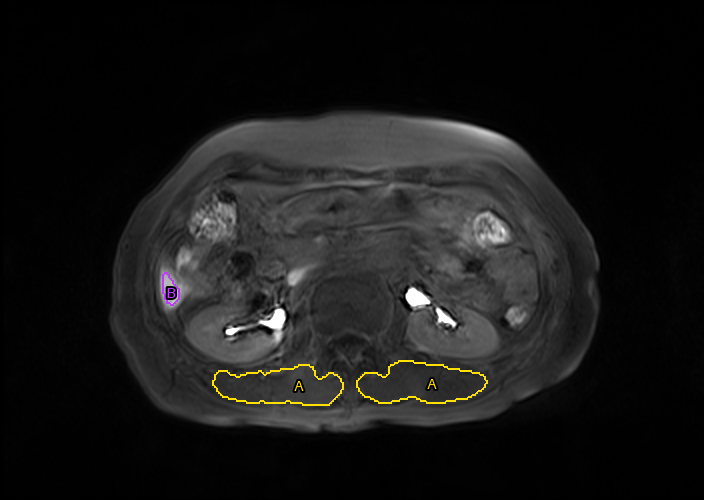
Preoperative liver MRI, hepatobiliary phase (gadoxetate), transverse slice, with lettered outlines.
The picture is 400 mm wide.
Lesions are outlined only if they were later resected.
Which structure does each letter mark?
A: paraspinal musculature
B: liver